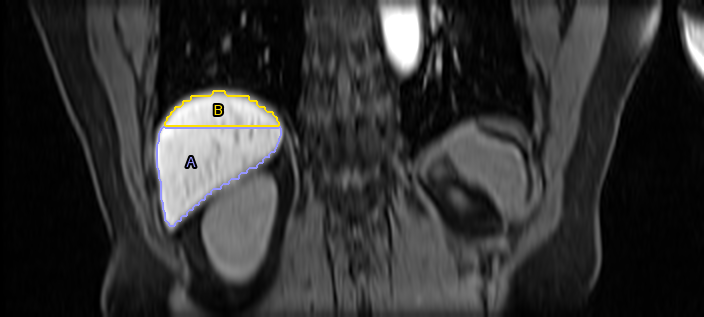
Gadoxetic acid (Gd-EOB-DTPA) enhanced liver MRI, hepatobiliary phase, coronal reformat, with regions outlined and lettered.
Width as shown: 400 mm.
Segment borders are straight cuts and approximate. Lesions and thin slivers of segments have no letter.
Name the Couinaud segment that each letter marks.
A: segment VI
B: segment VII